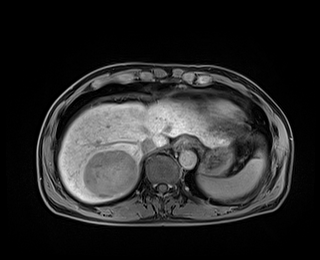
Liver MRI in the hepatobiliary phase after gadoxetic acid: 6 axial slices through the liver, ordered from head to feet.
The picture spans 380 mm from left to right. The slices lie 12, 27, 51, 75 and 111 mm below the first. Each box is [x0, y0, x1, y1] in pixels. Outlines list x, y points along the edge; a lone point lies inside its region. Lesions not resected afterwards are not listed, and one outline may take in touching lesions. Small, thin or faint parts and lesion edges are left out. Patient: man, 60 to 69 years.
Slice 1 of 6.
Seen here: the liver. Liver lesion 1 at [83, 150, 139, 199], 69 mm across on this slice, darker than the surrounding parenchyma.
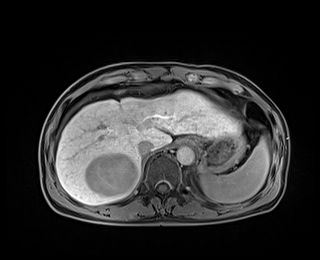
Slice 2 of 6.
Seen here: the liver. Liver lesion 1 at [85, 152, 138, 197], longest diameter 65 mm here, hypointense to the surrounding liver.
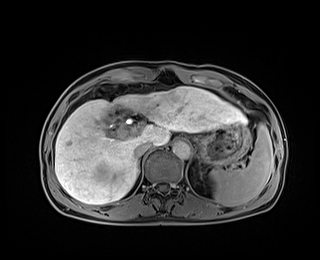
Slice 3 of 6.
Seen here: the liver. Liver lesion 1 at [92, 159, 127, 185], 44 mm across on this slice, darker than the surrounding parenchyma. Liver lesion 2 at [164, 90, 181, 101], 20 mm across on this slice.
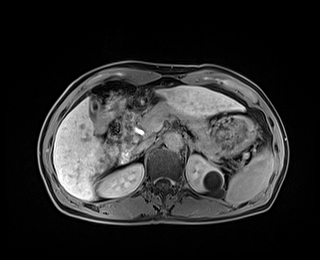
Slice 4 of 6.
Seen here: the liver.
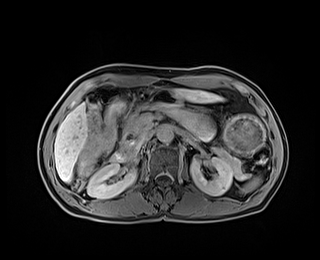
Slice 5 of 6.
Seen here: the liver.
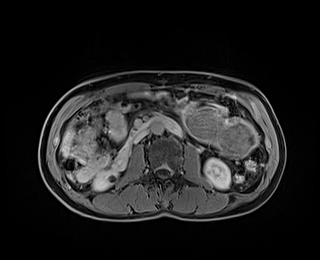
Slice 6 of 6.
Seen here: the liver.
Summary: liver lesion 1, up to 69 mm across; liver lesion 2, up to 21 mm across; later resected. Pathology after resection: hepatocellular carcinoma. Non-tumoral liver on pathology: fibrosis or cirrhosis.